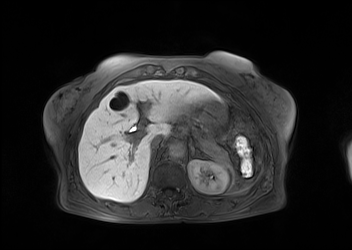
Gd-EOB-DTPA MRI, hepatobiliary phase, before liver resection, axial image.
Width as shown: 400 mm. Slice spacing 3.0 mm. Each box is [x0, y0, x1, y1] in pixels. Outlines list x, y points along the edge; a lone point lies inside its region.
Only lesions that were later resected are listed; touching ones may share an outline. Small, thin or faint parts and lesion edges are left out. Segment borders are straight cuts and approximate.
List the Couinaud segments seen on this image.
S1, S3, S4, S5 and S6.
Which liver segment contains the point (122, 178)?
S6.
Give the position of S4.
Outline 137,82 142,97 138,98 135,104 138,112 138,120 135,122 127,115 109,104 103,98 118,86 129,85.
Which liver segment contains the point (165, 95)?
S3.
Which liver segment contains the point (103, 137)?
S5.
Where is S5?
Outline 103,99 109,105 133,121 132,125 123,132 127,140 135,143 145,134 150,139 150,142 138,145 79,169 78,146 82,138 84,124.